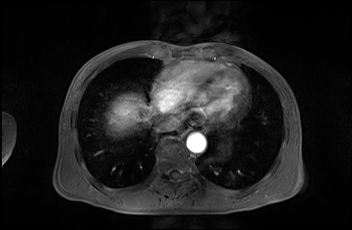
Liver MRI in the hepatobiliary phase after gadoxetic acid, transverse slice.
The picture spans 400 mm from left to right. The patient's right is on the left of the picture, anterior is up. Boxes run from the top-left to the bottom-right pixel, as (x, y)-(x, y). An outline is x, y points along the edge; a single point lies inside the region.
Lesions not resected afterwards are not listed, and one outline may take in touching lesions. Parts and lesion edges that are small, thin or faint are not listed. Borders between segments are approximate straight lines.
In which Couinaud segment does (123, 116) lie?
Segment VIII.
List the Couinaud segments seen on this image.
Segment VIII.
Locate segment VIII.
(123, 116).